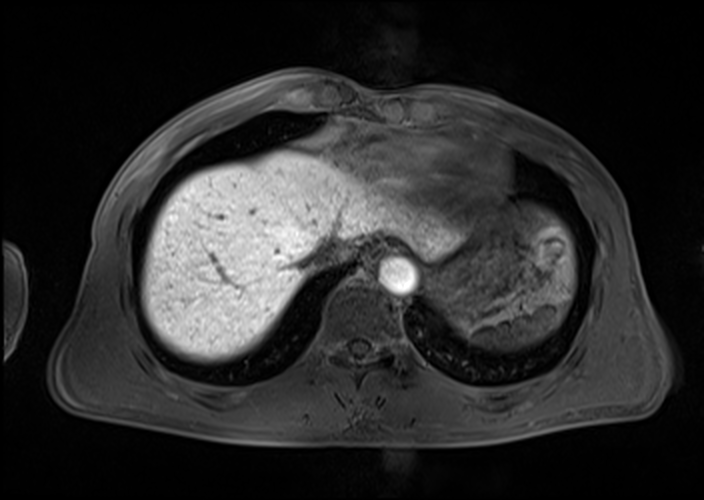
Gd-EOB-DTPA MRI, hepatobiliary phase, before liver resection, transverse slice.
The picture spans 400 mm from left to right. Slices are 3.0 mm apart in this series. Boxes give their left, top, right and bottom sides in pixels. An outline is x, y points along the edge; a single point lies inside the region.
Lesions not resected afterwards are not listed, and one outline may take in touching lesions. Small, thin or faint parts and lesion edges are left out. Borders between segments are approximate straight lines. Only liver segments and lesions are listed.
Segment II lies at (362, 209). Segment IV is seen at (301, 190). Segment VII is seen at (213, 321). Segment VIII: (208, 230).
No lesion that was later resected is cut by this slice.